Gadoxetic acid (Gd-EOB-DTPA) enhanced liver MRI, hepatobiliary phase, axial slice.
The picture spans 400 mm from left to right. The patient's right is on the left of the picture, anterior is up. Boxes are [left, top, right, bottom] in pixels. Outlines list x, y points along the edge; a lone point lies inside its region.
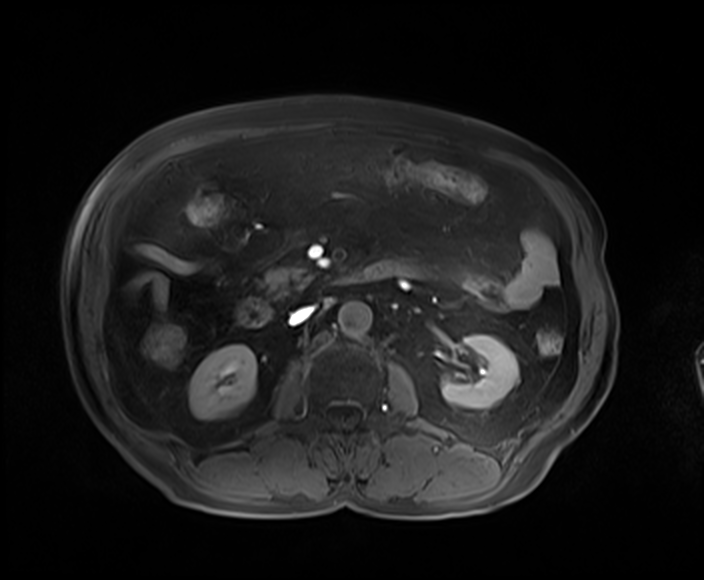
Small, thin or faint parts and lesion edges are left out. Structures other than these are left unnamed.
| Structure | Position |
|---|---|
| right paraspinal muscle group (erector spinae) | [198, 442, 339, 499] |
| left paraspinal muscle group (erector spinae) | [356, 438, 501, 503] |